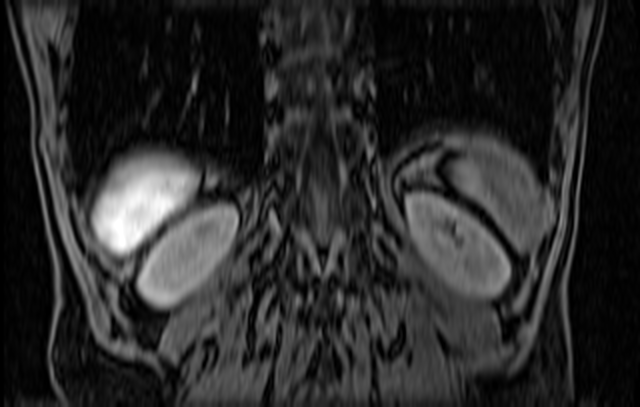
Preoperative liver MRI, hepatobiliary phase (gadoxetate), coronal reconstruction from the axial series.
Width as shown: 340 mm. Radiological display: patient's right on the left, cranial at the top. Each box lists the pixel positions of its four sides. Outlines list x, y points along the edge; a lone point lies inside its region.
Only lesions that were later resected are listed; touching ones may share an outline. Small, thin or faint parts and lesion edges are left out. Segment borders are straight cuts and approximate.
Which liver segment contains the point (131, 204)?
Segment VI.
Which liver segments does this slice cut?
Segment VI.
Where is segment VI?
Outline (139, 169) (190, 170) (187, 185) (195, 190) (180, 208) (173, 208) (152, 231) (141, 236) (128, 253) (119, 253) (104, 241) (90, 219) (90, 210) (96, 207) (104, 182) (111, 175).